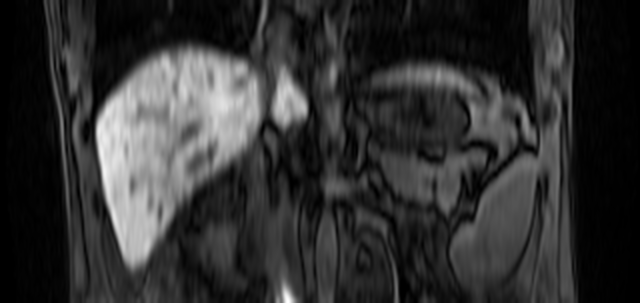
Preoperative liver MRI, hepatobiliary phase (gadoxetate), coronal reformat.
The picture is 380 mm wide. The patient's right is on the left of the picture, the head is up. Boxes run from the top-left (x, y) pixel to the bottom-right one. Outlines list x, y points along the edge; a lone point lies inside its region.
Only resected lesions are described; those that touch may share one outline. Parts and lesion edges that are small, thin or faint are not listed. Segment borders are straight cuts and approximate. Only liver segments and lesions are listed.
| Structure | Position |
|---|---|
| segment I | (272, 66) to (307, 124) |
| segment II | (376, 71) to (477, 90) |
| segment V | outline 194,121 257,121 257,124 247,132 243,141 236,135 202,135 200,130 194,129 |
| segment VI | (96, 121) to (243, 267) |
| segment VII | outline 173,45 206,45 209,51 219,51 221,56 229,56 233,61 225,74 212,85 207,85 197,97 193,120 100,120 112,92 144,61 150,61 160,51 170,51 |
| segment VIII | outline 234,61 243,61 257,82 257,120 194,120 198,97 207,86 212,86 224,76 |